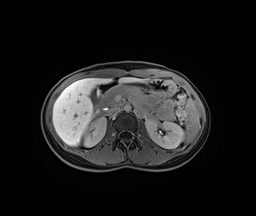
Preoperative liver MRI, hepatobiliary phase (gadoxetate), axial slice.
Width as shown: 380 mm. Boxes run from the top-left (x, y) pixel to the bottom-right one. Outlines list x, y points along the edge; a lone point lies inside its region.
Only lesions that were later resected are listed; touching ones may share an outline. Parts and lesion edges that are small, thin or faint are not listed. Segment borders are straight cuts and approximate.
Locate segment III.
Outline 124,77 132,77 133,78 141,79 142,80 141,81 134,81 133,82 120,82 119,80.
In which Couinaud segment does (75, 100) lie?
Segment V.
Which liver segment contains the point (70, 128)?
Segment VI.
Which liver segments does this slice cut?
Segments III, IV, V and VI.